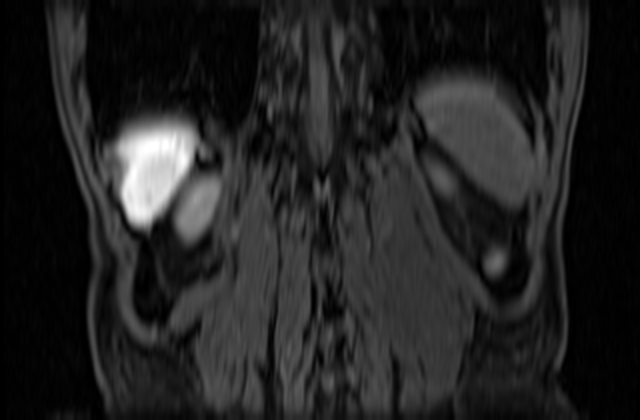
Preoperative liver MRI, hepatobiliary phase (gadoxetate), coronal reconstruction from the axial series.
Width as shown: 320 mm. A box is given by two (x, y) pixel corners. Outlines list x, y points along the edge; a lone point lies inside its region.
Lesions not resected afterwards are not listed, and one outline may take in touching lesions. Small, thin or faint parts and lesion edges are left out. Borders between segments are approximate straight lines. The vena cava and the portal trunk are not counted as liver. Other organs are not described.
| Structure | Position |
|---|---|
| liver | (116, 119)-(197, 230) |
| spleen | (430, 91)-(529, 202) |
No lesion that was later resected is cut by this slice.